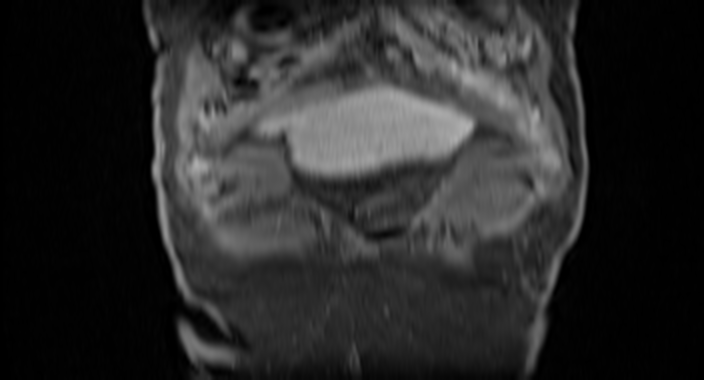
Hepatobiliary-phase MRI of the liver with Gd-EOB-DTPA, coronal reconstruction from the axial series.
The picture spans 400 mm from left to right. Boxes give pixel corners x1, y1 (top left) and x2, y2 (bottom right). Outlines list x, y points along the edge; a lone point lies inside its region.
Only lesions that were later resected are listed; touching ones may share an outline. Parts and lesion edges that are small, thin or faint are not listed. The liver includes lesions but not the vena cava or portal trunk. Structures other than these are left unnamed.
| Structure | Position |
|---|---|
| liver | x1=258 y1=79 x2=475 y2=178 |
No lesion that was later resected is cut by this slice.